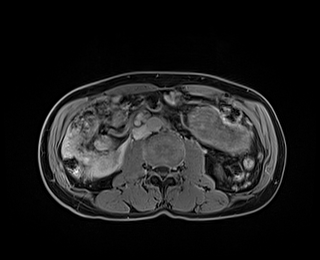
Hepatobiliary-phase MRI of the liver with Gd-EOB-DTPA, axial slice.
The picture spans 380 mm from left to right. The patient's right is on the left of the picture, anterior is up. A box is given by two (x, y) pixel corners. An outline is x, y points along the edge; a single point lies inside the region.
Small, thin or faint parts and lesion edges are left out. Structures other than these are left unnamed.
Right back muscle group (paraspinal): outline (140, 183) (146, 191) (147, 186) (150, 185) (155, 186) (159, 190) (160, 200) (151, 209) (137, 209) (131, 204) (129, 204) (127, 211) (113, 211) (101, 207) (96, 202) (96, 197) (104, 191) (121, 191) (122, 189) (130, 185). The left back muscle group (paraspinal) lies at outline (185, 183) (192, 183) (205, 193) (210, 191) (220, 191) (226, 196) (227, 202) (220, 209) (209, 212) (202, 212) (195, 209) (175, 209) (168, 201) (167, 190) (172, 187) (182, 187).